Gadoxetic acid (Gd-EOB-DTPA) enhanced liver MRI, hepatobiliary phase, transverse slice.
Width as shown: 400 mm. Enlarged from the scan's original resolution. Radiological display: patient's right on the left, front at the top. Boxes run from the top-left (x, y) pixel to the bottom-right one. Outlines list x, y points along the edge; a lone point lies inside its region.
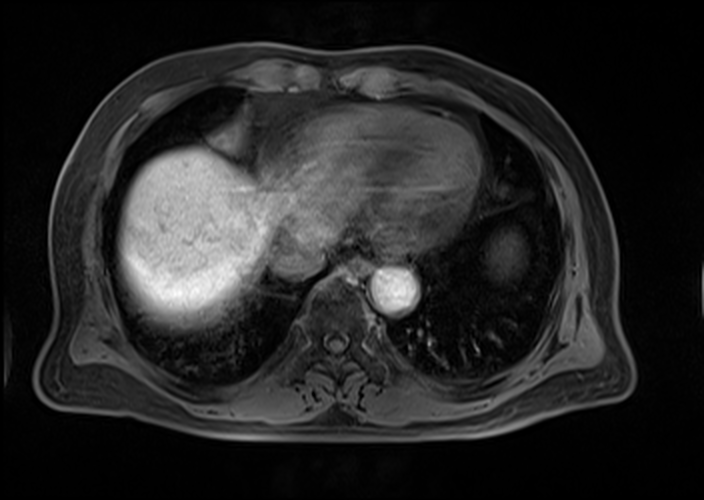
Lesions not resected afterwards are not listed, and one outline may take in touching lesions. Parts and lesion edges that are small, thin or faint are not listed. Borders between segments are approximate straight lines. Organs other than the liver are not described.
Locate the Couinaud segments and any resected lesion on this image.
Segment IV: (196, 177). Segment VII lies at (189, 310). Segment VIII lies at (170, 251).
This slice passes through no resected lesion.